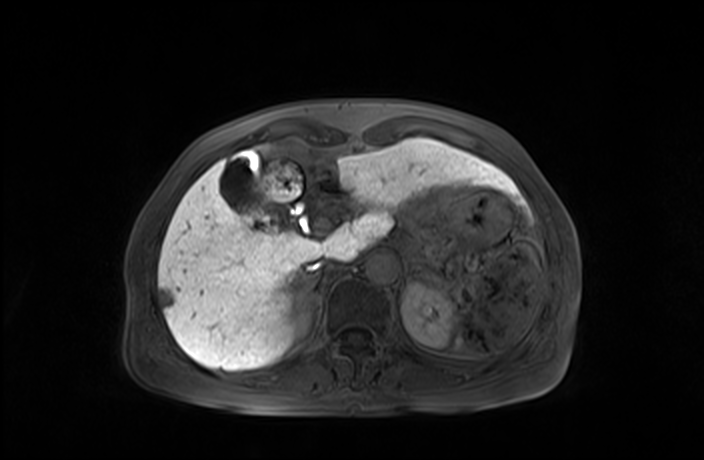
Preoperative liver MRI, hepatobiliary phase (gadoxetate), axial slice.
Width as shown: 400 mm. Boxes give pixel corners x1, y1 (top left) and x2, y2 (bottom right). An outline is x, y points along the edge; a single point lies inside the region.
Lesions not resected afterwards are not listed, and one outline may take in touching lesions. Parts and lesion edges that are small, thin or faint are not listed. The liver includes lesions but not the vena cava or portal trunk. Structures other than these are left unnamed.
The liver lies at outline 224,158 219,193 258,232 295,232 319,244 336,228 368,210 383,210 393,218 393,227 358,249 355,257 347,261 326,257 316,247 315,253 293,270 279,292 291,330 289,347 273,363 257,369 214,369 196,363 174,339 158,303 160,256 168,228 192,186 and box x1=338 y1=138 x2=525 y2=205. Spleen: x1=466 y1=248 x2=541 y2=349. Focal liver lesion: x1=158 y1=286 x2=175 y2=307, 13 mm across on this slice, darker than the surrounding parenchyma.